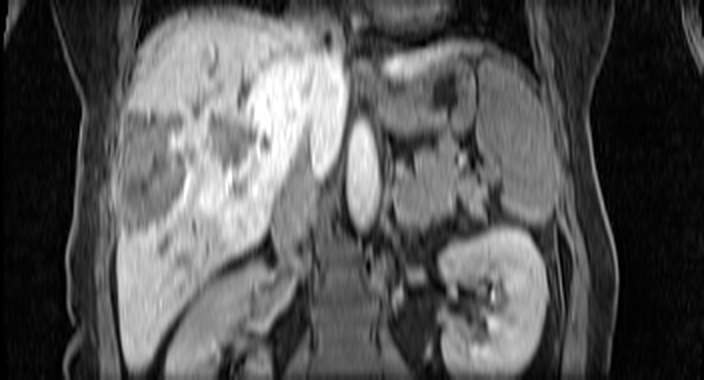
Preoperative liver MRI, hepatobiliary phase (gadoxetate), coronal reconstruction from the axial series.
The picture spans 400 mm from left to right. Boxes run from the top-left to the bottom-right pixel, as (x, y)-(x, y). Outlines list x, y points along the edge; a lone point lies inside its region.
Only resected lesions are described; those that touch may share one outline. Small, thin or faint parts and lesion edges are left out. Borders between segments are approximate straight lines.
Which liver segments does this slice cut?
Segments I, II, V and VIII.
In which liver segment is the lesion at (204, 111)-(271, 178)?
Segment VIII.
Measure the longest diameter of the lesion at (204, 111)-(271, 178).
About 42 mm.
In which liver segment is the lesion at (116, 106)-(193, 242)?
Segments V and VIII.
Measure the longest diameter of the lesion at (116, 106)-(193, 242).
About 80 mm.
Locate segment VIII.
(118, 5)-(313, 163).
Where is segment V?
(110, 163)-(287, 374).
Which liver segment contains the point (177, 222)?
Segment V.